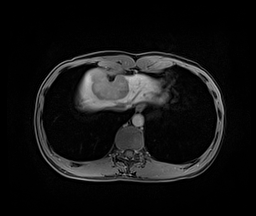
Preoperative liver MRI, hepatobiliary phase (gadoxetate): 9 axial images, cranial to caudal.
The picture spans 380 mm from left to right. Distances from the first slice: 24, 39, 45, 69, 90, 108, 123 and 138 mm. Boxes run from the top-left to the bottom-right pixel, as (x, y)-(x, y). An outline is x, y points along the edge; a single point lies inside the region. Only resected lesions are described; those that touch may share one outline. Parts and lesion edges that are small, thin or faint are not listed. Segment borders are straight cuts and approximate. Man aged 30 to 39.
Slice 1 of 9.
Seen here: the liver. Lesion at (90, 70)-(128, 99), longest diameter 63 mm here, darker than the surrounding parenchyma.
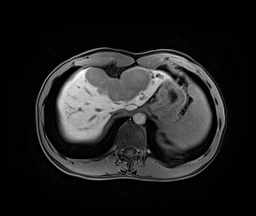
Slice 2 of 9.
Seen here: the liver. Lesion at (85, 68)-(149, 100), measuring 97 mm on this slice, hypointense relative to the liver.
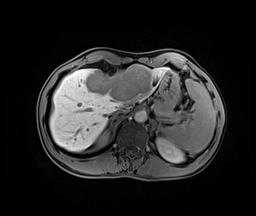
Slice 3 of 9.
Seen here: the liver. Lesion at (87, 64)-(152, 100), measuring 100 mm on this slice, darker than the surrounding parenchyma.
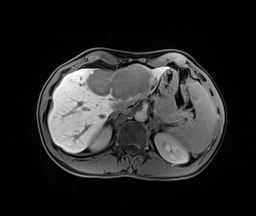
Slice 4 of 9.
Seen here: the liver. Lesion at (87, 64)-(150, 99), 96 mm across on this slice, hypointense to the surrounding liver.
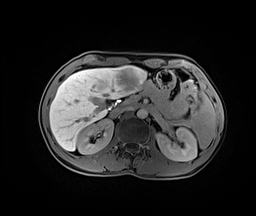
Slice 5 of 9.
Seen here: the liver. Lesion at (116, 68)-(138, 90), measuring 36 mm on this slice, hypointense to the surrounding liver.
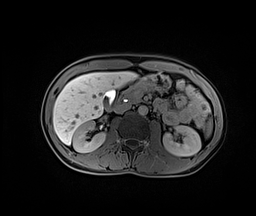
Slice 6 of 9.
Seen here: the liver.
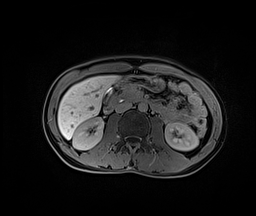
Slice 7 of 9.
Seen here: the liver.
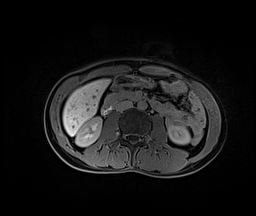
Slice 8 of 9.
Seen here: segments V and VI.
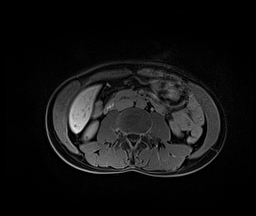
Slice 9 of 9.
Seen here: the liver.
Overall: lesion, up to 100 mm across; later resected. Pathology after resection: malignant liver tumor, subtype not specified.